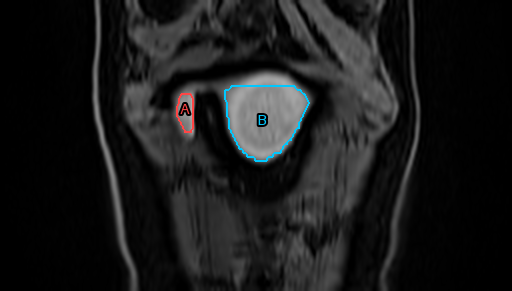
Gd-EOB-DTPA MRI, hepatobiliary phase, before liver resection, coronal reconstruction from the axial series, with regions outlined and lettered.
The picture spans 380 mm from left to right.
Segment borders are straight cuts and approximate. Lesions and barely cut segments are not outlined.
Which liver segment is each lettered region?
A: segment IV
B: segment III